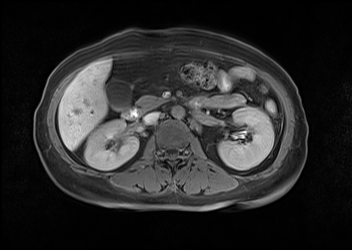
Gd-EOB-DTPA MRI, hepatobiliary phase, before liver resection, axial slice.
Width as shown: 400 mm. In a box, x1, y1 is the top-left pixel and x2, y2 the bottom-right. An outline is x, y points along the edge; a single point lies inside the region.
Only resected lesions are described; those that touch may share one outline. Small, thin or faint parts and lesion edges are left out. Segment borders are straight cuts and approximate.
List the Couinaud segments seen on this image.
Segment V.
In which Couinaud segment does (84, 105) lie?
Segment V.